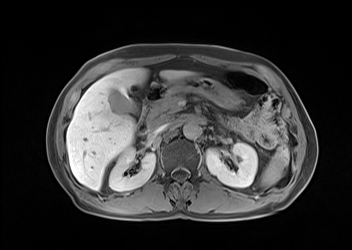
Gadoxetic acid (Gd-EOB-DTPA) enhanced liver MRI, hepatobiliary phase, axial image.
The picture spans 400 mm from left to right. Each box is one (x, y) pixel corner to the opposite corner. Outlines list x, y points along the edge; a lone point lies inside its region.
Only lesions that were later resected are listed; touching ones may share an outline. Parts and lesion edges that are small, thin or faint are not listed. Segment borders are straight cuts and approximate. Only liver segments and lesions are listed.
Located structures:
- Segment III: (160, 70) to (199, 79)
- Segment IV: (99, 68) to (149, 89)
- Segment V: (67, 81) to (133, 162)
- Segment VI: outline 122,149 123,149 115,155 104,167 99,190 93,190 87,185 80,182 74,175 70,163